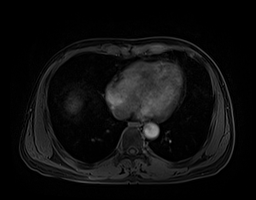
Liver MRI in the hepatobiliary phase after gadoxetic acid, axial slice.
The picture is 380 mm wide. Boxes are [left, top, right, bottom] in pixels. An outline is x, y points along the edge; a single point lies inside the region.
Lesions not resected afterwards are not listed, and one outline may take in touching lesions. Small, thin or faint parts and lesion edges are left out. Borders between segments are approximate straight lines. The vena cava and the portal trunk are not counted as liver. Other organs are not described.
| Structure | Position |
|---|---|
| liver | [67, 96, 81, 112] |
No resected lesion lies on this slice.